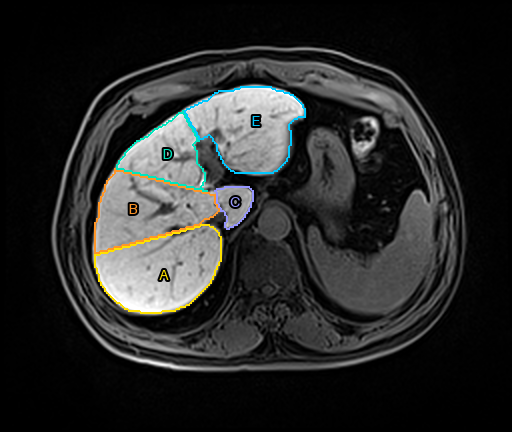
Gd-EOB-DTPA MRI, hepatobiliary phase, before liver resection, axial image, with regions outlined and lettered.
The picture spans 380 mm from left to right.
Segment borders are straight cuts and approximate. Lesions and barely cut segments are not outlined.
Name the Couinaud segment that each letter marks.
A: Couinaud segment VII
B: Couinaud segment VIII
C: Couinaud segment I
D: Couinaud segment IV
E: Couinaud segment III